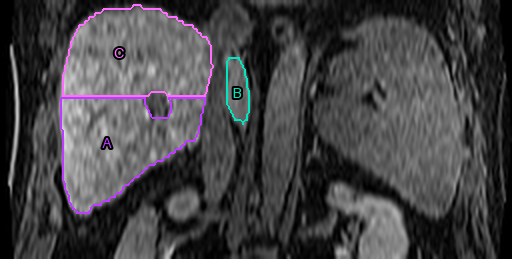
Liver MRI in the hepatobiliary phase after gadoxetic acid, coronal reformatted image, with lettered outlines.
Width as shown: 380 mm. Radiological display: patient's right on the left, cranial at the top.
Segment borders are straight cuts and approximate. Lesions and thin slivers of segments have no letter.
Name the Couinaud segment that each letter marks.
A: Couinaud segment V
B: Couinaud segment I
C: Couinaud segment VIII